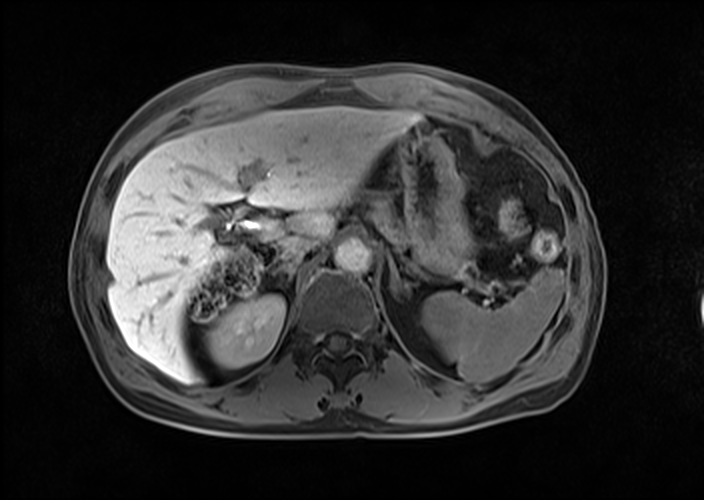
Liver MRI in the hepatobiliary phase after gadoxetic acid, axial slice.
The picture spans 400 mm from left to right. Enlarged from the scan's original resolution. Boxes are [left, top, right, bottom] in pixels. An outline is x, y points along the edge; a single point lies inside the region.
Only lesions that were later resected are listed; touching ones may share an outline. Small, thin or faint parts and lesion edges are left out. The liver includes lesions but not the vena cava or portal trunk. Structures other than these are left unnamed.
The liver is seen at outline 332,106 421,112 421,119 373,158 349,199 329,212 335,225 325,239 286,229 286,218 305,209 256,207 247,195 205,204 205,229 221,246 221,261 185,296 181,326 201,383 170,379 126,345 108,303 106,246 124,180 154,146 198,128 266,110. Spleen: outline 550,268 561,274 561,295 539,337 509,369 479,379 462,377 458,358 438,343 436,330 426,319 428,302 436,296 451,296 469,302 480,314 503,312 532,287 538,272 545,274. The right back muscle group (paraspinal) occupies outline 288,368 291,368 291,379 302,384 309,384 310,378 323,376 333,386 315,402 317,415 307,419 287,415 279,419 246,417 220,405 224,396 235,398 253,394 255,398 266,384. Left back muscle group (paraspinal): outline 384,364 409,378 416,390 434,398 453,394 461,398 461,405 449,415 427,419 362,413 362,398 350,391 350,382 360,374 377,382 384,375.
No lesion that was later resected is cut by this slice.